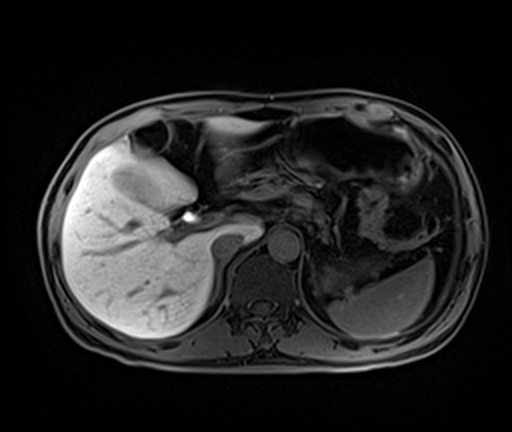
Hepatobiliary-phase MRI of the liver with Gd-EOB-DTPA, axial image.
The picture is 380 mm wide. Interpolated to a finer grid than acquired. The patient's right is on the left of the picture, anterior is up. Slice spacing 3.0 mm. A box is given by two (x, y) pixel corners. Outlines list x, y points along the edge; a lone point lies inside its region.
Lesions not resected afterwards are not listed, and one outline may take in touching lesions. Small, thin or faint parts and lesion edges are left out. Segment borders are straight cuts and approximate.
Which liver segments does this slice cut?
Segments I, III, IV, V and VI.
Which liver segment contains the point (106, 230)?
Segment V (right anterior section, inferior).
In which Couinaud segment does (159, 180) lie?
Segment IV (left medial section).